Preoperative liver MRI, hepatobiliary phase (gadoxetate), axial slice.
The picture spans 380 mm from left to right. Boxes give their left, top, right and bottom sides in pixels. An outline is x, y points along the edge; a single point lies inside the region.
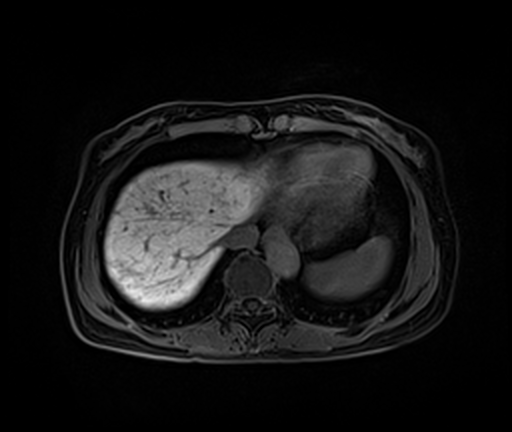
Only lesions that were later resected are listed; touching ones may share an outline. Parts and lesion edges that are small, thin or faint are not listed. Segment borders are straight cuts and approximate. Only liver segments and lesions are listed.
Segment II is seen at (242, 190). Segment IV: (192, 186). Segment VII lies at (165, 281). Segment VIII lies at (141, 228).
This slice passes through no resected lesion.